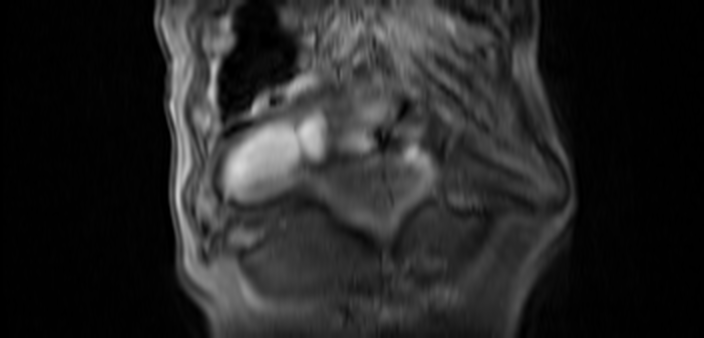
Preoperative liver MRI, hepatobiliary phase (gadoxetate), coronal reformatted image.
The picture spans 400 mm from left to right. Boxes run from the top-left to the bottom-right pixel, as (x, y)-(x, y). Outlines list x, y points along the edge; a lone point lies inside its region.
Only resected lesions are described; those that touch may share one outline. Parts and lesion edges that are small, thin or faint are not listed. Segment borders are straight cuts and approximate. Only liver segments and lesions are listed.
Segment III (left lateral section, inferior) lies at (313, 143). Segment IV (left medial section) lies at (266, 158).
This slice passes through no resected lesion.